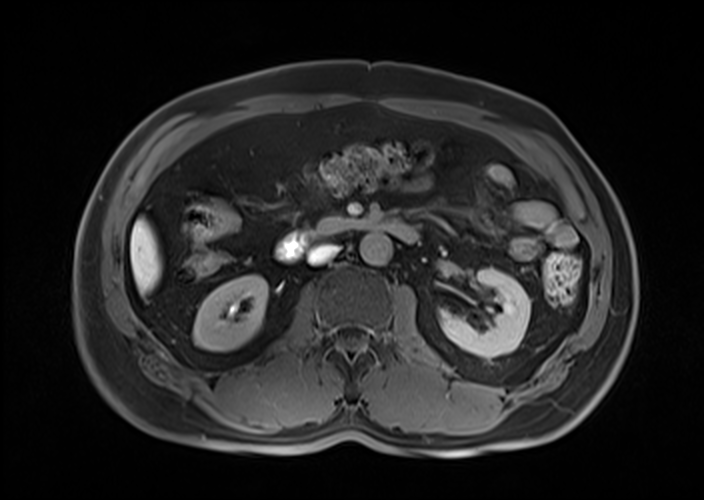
Hepatobiliary-phase MRI of the liver with Gd-EOB-DTPA, transverse slice.
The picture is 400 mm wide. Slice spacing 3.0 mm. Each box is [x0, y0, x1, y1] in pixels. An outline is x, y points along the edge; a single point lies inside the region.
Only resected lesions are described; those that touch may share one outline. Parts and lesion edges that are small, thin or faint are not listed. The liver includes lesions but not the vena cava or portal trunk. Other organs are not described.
Liver: outline 138,218 145,218 153,228 159,250 159,271 147,293 138,291 132,273 132,230. The right paraspinal musculature lies at outline 286,356 329,364 339,374 339,395 323,419 287,425 250,425 226,417 212,403 210,396 220,382 257,372. The left paraspinal musculature lies at outline 390,362 423,366 448,382 487,388 499,402 497,411 487,423 467,431 418,431 386,423 370,413 360,395 360,378 372,364 385,368.
No resected lesion lies on this slice.